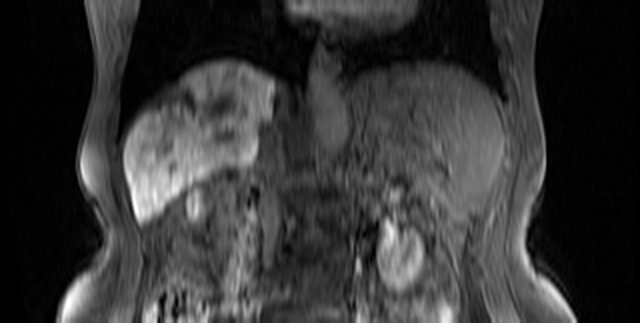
Preoperative liver MRI, hepatobiliary phase (gadoxetate), coronal reformatted image.
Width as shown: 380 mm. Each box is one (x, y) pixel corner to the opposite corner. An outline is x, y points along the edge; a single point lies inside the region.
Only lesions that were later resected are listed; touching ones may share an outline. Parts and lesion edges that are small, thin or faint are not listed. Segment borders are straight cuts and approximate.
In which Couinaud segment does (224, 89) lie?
Segment VII (right posterior section, superior).
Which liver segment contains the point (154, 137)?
Segment V (right anterior section, inferior).
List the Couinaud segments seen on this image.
Segments V, VI and VII.
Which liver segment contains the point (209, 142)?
Segment VI (right posterior section, inferior).